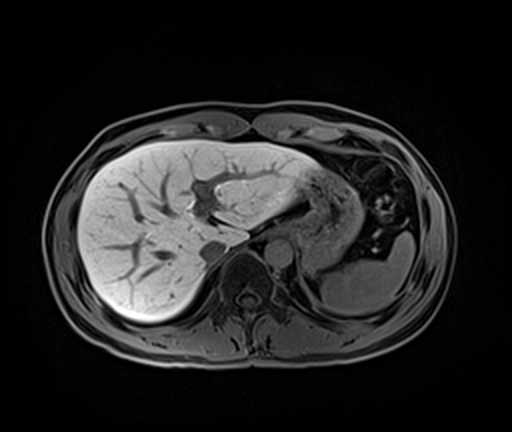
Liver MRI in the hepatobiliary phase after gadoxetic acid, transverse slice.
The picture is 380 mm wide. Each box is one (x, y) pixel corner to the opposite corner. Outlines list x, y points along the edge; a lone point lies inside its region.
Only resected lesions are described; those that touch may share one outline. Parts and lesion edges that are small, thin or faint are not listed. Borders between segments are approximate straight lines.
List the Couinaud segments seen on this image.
Segments I, III, IV, VII and VIII.
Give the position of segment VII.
(82, 252) to (203, 321).
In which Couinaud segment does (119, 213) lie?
Segment VIII.
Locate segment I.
Outline 204,224 229,224 247,230 249,235 241,243 226,247 219,241 206,241 202,237.